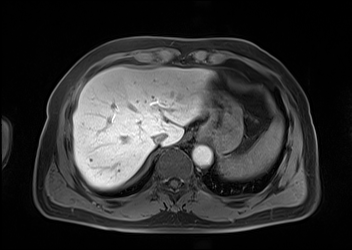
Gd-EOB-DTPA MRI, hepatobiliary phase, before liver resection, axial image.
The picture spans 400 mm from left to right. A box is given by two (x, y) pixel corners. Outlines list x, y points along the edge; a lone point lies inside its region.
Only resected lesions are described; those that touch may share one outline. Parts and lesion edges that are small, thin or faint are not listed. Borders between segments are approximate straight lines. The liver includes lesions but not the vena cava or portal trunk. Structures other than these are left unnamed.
{"liver": "(73, 66)-(214, 188)", "spleen": "outline (274, 122) (278, 123) (280, 126) (279, 146) (274, 157) (263, 168) (251, 173) (250, 175) (229, 175) (224, 168) (225, 161) (229, 158) (238, 157) (241, 154) (250, 151) (259, 142) (261, 137) (269, 130) (271, 124)", "liver lesion": "(177, 94)-(185, 104); lying in S2; longest diameter 14 mm here"}